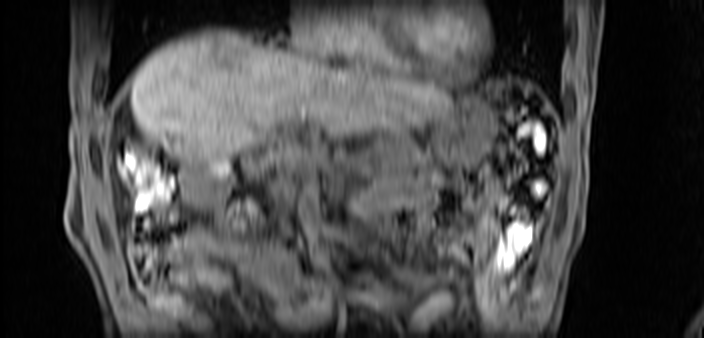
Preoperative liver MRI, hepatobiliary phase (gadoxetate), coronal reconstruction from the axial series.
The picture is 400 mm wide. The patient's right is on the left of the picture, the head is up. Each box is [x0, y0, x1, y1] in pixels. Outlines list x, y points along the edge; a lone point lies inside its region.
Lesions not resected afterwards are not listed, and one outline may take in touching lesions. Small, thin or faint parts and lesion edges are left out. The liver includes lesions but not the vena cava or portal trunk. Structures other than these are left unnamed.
The liver is seen at outline 199,26 232,32 315,74 356,74 377,85 442,90 451,109 422,126 392,131 327,131 318,120 301,120 298,126 259,131 254,142 242,142 241,151 231,157 172,157 160,151 163,142 149,142 140,130 130,109 132,75 169,42. Hepatic lesion: outline 217,37 238,37 241,42 250,42 255,51 251,54 253,61 249,64 249,67 209,68 206,59 212,56 212,48 216,46, longest diameter 29 mm here.